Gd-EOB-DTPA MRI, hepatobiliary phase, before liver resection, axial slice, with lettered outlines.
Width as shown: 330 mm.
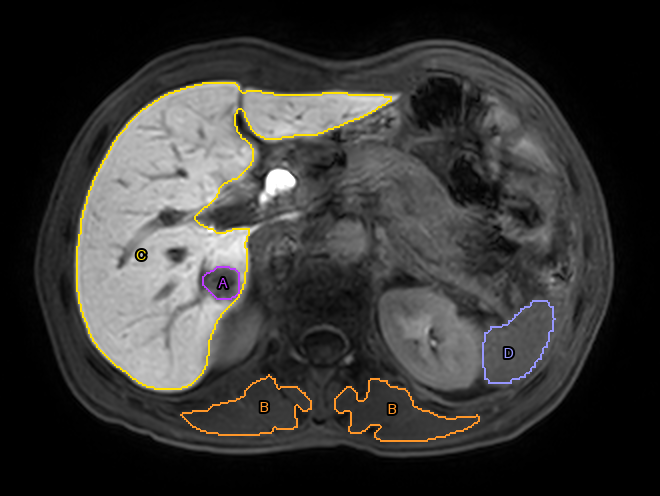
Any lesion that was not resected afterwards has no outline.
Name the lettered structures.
A: focal liver lesion (later resected)
B: paraspinal muscle group (erector spinae)
C: liver
D: spleen